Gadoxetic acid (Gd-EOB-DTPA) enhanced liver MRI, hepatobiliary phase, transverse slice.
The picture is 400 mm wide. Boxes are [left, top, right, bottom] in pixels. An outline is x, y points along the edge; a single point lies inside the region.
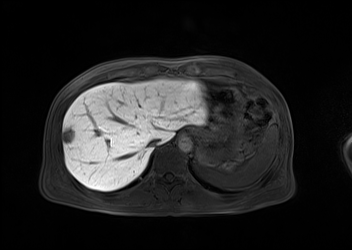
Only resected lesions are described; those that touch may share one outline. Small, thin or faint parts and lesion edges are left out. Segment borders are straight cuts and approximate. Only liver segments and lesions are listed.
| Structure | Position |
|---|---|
| segment 1 | (165, 136) |
| segment 2 | (176, 103) |
| segment 4 | (131, 103) |
| segment 7 | (113, 174) |
| segment 8 | (89, 136) |
| focal liver lesion | [62, 128, 74, 143]; lying in segment 8; longest diameter 19 mm here; darker than the surrounding parenchyma |